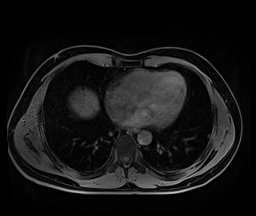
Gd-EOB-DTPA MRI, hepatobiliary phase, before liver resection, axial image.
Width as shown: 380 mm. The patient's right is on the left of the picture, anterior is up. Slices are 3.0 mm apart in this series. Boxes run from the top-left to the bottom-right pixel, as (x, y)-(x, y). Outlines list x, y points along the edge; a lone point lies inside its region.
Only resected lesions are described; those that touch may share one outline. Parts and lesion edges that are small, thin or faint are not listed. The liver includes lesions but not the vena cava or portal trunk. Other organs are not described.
The liver occupies outline (77, 86) (85, 88) (92, 94) (96, 107) (95, 113) (92, 116) (79, 117) (72, 112) (69, 104) (68, 96) (72, 89).